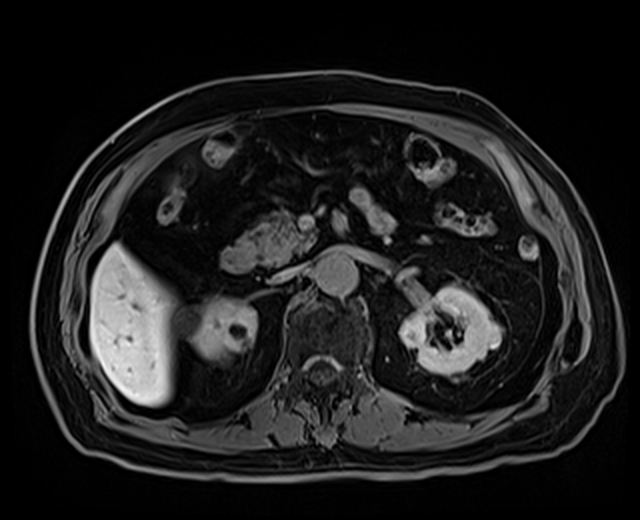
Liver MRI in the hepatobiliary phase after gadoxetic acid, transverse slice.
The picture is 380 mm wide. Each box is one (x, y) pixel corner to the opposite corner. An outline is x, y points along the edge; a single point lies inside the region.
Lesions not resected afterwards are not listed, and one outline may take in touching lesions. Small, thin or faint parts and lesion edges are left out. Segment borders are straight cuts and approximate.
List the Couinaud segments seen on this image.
S5 and S6.
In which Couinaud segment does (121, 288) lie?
S5.
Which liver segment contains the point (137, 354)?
S6.